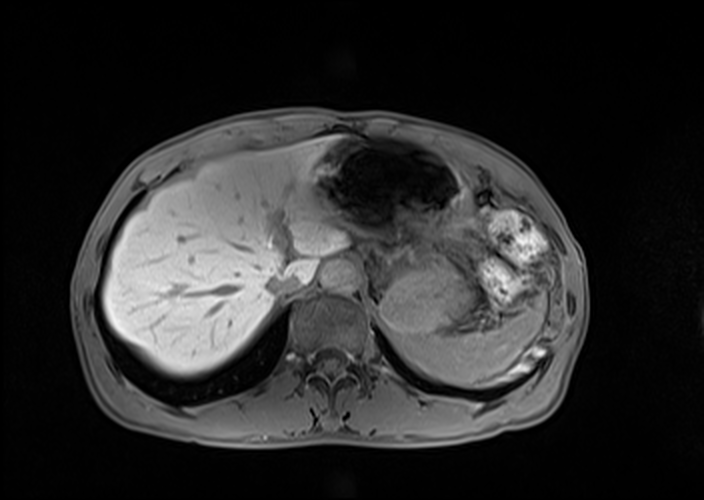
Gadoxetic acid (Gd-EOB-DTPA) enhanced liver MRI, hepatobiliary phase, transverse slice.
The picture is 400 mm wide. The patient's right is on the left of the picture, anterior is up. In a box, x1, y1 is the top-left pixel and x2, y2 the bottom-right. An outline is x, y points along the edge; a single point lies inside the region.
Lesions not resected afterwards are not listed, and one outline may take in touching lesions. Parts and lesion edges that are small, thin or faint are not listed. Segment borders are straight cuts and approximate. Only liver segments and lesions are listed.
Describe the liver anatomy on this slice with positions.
S1 is seen at x1=278 y1=256 x2=319 y2=283. S2: outline 334,134 341,134 343,139 334,141 315,160 311,189 323,212 323,221 332,230 343,232 349,243 319,257 300,255 288,227 278,150. S4 occupies outline 268,150 277,150 279,154 279,173 287,208 287,223 280,217 273,228 273,245 281,254 279,265 178,185 178,182 193,178 208,162 234,154. S7: outline 248,286 265,286 273,298 269,311 231,355 213,367 193,373 174,373 160,367 137,343 118,333 106,315. S8 is seen at outline 174,184 271,260 277,271 265,285 236,287 106,313 104,288 112,254 124,226 150,203 156,192.
No resected lesion lies on this slice.